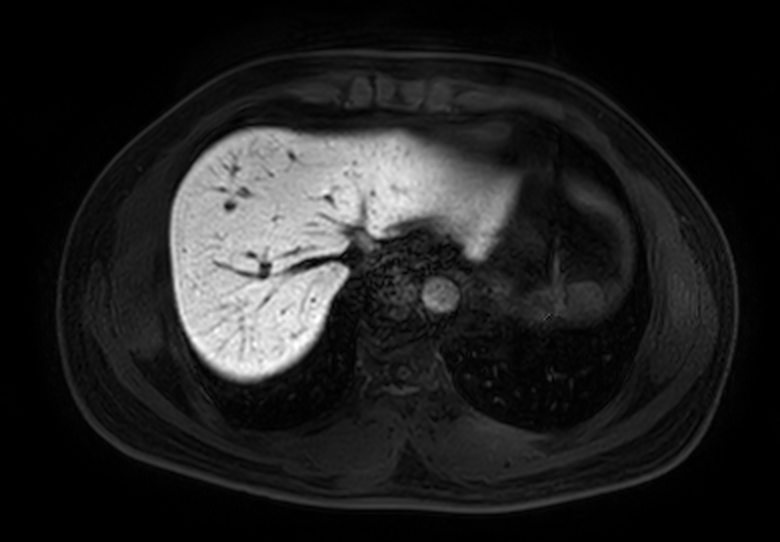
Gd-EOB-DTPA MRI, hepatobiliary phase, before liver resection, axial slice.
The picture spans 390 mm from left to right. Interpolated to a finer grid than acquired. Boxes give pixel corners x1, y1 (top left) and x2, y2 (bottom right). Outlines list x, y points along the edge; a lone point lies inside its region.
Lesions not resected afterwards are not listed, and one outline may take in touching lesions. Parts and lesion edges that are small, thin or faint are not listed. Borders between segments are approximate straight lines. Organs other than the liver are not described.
Segment II lies at (390, 178). Segment IV: (291, 163). Segment VII: (246, 326). Segment VIII is seen at (226, 223).